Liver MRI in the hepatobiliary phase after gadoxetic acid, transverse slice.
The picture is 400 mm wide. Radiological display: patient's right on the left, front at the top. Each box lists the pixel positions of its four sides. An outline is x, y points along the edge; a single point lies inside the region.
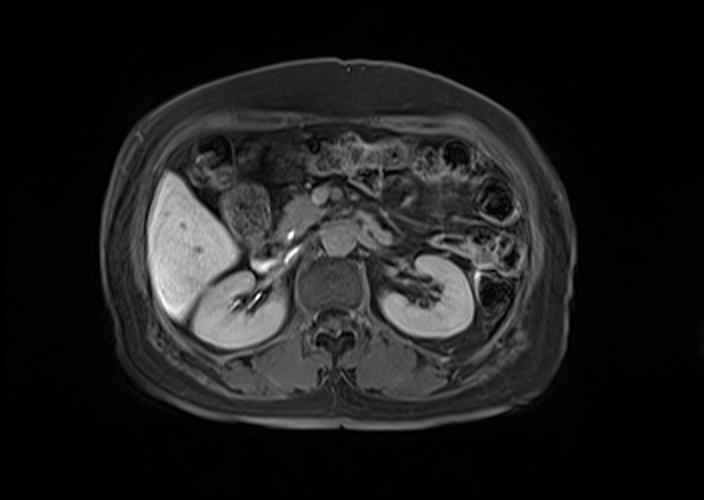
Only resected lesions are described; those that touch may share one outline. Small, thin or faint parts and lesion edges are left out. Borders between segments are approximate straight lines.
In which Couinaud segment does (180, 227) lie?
Segment V.
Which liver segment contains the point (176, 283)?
Segment VI.
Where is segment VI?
Outline (202, 258) (239, 259) (224, 269) (193, 300) (183, 319) (174, 319) (166, 313) (154, 295) (148, 260).
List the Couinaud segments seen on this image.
Segments V and VI.